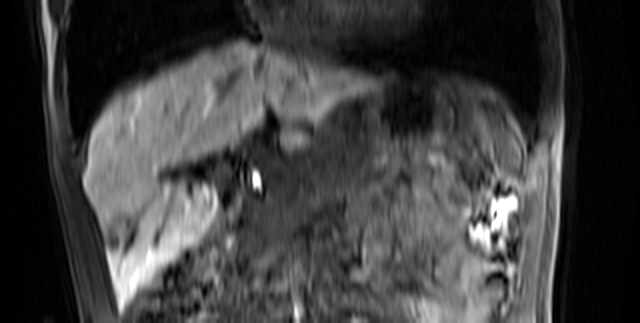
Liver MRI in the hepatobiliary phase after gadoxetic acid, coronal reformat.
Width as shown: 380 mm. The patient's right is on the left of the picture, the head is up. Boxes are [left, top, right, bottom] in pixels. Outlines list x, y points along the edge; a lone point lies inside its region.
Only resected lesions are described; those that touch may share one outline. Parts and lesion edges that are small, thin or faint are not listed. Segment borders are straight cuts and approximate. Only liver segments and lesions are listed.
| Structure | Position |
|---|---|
| S1 | outline 290,121 293,121 295,126 300,126 307,137 305,145 301,145 299,150 284,150 284,147 280,145 280,137 284,127 288,126 |
| S2 | outline 271,50 277,56 293,56 295,61 311,61 313,66 331,66 333,71 366,76 377,82 377,89 365,90 362,95 343,95 322,115 275,115 260,104 260,71 264,56 |
| S4 | outline 231,45 250,45 263,56 259,71 259,104 265,109 254,125 239,130 225,145 218,145 232,69 |
| S5 | outline 87,166 217,167 159,172 163,182 184,187 190,196 198,187 205,197 220,197 217,215 195,251 165,261 122,307 104,251 104,223 84,185 |
| S8 | outline 219,45 229,46 231,69 213,150 203,150 193,160 179,160 176,166 88,165 92,127 117,91 150,81 166,66 192,61 201,50 217,50 |
| liver lesion | outline 123,217 139,218 137,223 139,230 135,245 117,246 115,251 108,251 108,243 104,240 108,235 108,228 114,227 115,235 121,241 124,235 122,230 124,225; in S5; longest diameter 27 mm here; hypointense to the surrounding liver |